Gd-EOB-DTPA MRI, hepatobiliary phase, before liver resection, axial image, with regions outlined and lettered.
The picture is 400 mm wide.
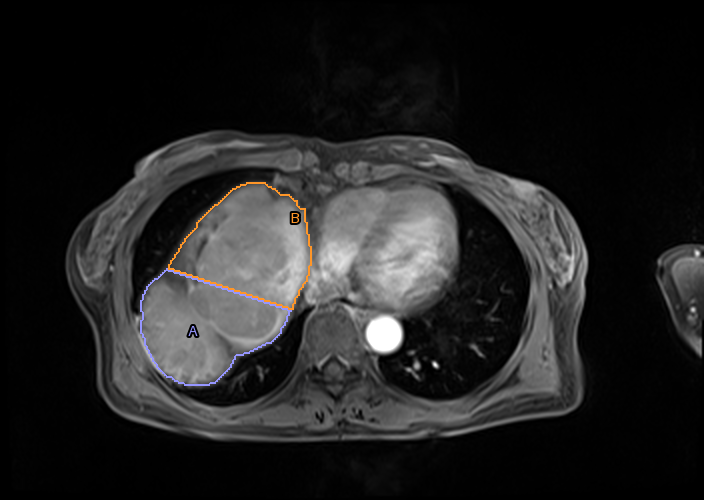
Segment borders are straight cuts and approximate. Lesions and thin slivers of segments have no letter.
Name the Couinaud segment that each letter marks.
A: segment VII
B: segment VIII